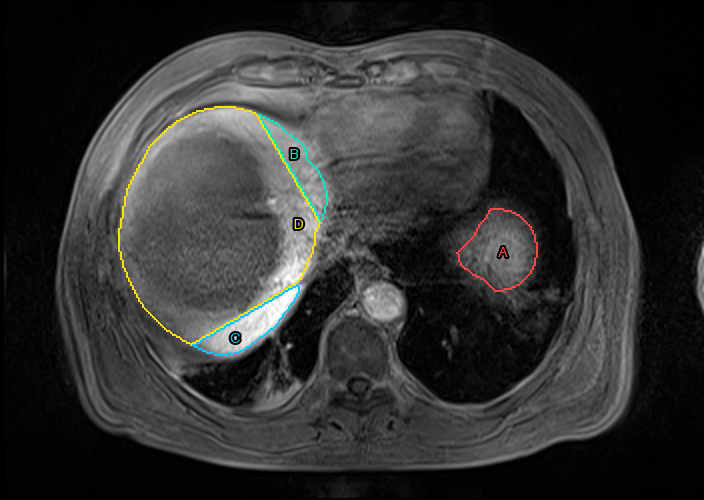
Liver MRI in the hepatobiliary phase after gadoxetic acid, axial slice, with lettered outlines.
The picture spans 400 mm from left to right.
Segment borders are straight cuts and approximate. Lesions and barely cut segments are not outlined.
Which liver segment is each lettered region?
A: segment II (left lateral section, superior)
B: segment IV (left medial section)
C: segment VII (right posterior section, superior)
D: segment VIII (right anterior section, superior)